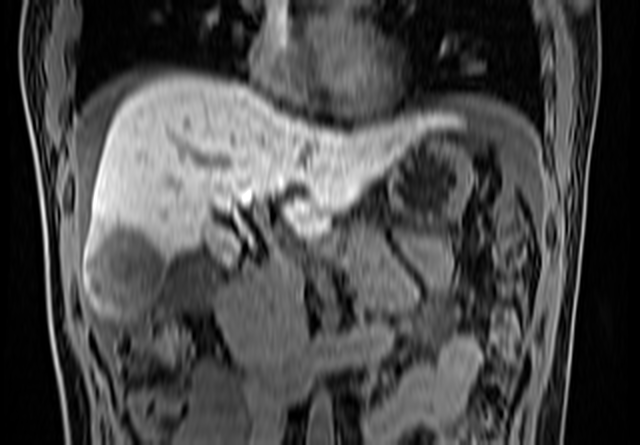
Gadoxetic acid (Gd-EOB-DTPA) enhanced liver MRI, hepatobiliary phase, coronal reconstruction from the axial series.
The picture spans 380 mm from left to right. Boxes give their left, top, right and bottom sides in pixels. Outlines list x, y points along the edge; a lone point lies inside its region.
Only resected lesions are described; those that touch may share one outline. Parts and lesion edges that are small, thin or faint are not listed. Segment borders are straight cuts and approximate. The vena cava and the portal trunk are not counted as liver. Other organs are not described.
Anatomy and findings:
- Liver: outline (161, 71) (198, 71) (246, 86) (279, 116) (316, 131) (363, 131) (417, 111) (456, 111) (465, 125) (416, 136) (367, 178) (347, 211) (329, 213) (320, 237) (301, 237) (282, 211) (302, 186) (231, 196) (226, 206) (211, 208) (196, 247) (171, 254) (155, 307) (145, 307) (132, 323) (99, 323) (82, 271) (96, 178) (122, 102)
- Spleen: left=494, top=202, right=519, bottom=227
- Focal liver lesion: left=86, top=223, right=163, bottom=323; located in S5; 62 mm across on this slice; hypointense to the surrounding liver